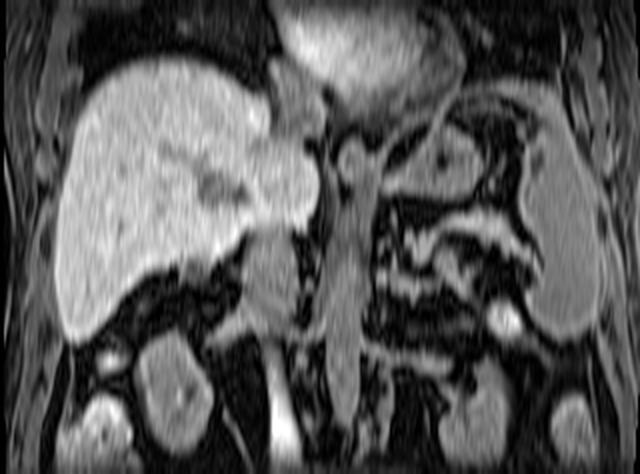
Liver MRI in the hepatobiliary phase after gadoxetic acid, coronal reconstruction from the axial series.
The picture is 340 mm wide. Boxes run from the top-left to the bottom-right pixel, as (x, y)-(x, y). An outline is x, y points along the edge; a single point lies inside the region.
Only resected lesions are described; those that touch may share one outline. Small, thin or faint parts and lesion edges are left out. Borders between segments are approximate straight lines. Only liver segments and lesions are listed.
Segment I lies at (285, 186). Segment V lies at (111, 231). Segment VIII is seen at (165, 118).